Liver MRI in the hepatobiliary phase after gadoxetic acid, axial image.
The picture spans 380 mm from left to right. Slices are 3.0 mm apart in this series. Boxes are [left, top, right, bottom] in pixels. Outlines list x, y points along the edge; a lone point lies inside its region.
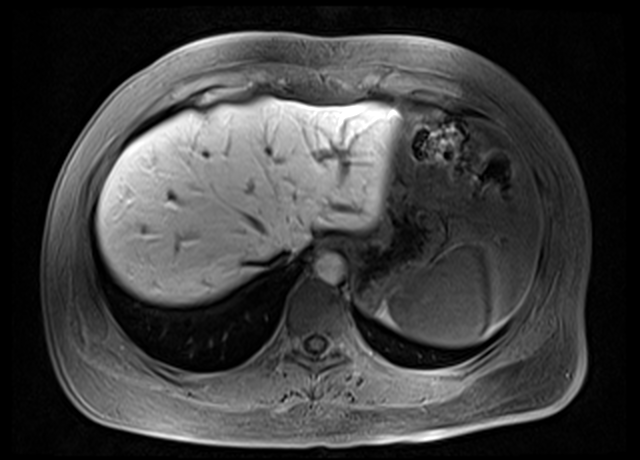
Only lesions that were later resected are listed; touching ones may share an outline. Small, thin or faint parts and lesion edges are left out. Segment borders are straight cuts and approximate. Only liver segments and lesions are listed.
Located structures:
- Segment I: (296, 239)
- Segment II: (333, 159)
- Segment IV: (231, 150)
- Segment VII: (164, 285)
- Segment VIII: (154, 213)